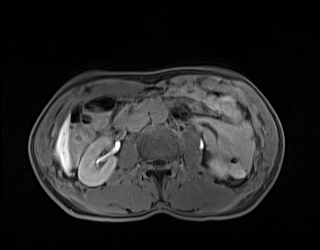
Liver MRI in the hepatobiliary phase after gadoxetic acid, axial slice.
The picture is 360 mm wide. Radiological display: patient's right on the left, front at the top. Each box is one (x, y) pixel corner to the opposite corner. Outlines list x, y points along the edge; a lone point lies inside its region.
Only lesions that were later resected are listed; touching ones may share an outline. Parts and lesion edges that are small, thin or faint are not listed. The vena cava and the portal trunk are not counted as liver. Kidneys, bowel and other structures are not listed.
{"liver": "outline 68,115 69,115 68,154 70,158 71,168 68,173 66,173 60,165 53,151 55,149 55,145 57,142 62,124", "right paraspinal muscle group (erector spinae)": "(84, 180) to (156, 210)", "left paraspinal muscle group (erector spinae)": "(164, 177) to (232, 210)"}
This slice passes through no resected lesion.